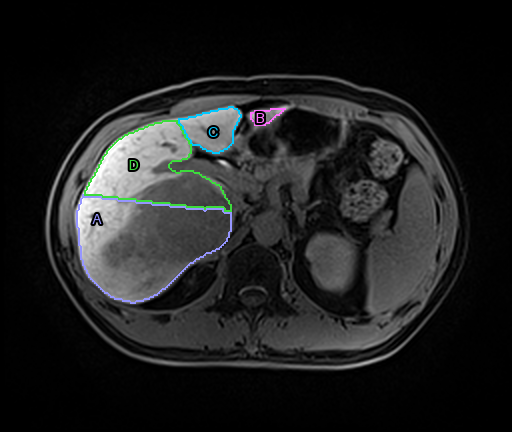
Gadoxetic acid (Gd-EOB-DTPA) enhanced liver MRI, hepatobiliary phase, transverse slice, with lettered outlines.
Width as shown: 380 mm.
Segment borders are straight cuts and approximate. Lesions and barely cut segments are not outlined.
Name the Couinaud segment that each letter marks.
A: segment 6
B: segment 3
C: segment 4
D: segment 5